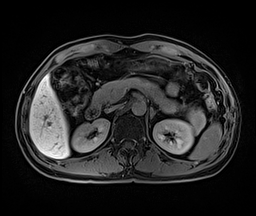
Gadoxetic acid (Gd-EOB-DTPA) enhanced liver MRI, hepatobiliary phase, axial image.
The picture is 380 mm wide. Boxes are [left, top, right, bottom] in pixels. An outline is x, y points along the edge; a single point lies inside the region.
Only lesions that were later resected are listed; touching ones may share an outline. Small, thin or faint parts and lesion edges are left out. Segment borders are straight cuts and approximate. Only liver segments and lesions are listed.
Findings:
- Segment 5: outline 47,75 48,76 49,86 57,100 66,124 66,127 30,134 31,105 40,82
- Segment 6: outline 63,128 67,129 67,145 69,153 67,156 62,158 55,158 44,154 39,150 31,137 31,135 34,134
This slice passes through no resected lesion.